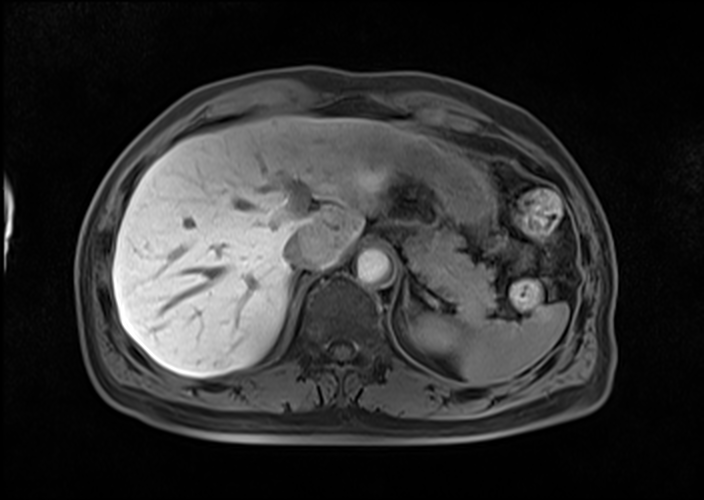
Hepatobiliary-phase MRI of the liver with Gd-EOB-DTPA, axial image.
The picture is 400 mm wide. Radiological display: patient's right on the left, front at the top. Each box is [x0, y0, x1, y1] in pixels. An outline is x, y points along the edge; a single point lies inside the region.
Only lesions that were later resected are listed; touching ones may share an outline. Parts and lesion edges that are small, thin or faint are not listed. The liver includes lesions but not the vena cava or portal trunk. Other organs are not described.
Liver: [112, 114, 417, 377]. The spleen lies at outline 554,302 567,306 569,319 539,359 515,375 496,377 491,383 476,383 466,375 462,348 468,338 481,334 484,328 531,320. Focal liver lesion: outline 342,184 365,190 371,205 364,203 357,208 357,237 331,261 318,265 311,259 304,259 296,232 310,221 324,202 333,204 344,199 346,194, 52 mm across on this slice.